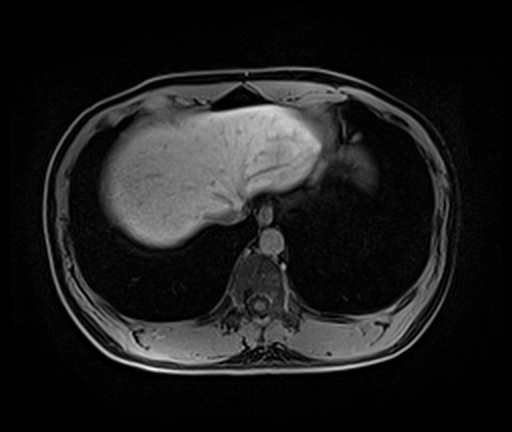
Liver MRI in the hepatobiliary phase after gadoxetic acid, axial image.
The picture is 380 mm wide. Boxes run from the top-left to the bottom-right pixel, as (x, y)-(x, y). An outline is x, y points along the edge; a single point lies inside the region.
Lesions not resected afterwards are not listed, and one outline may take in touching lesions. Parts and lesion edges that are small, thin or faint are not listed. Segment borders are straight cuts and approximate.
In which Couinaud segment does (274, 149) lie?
Segment II.
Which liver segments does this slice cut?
Segments II, IV, VII and VIII.